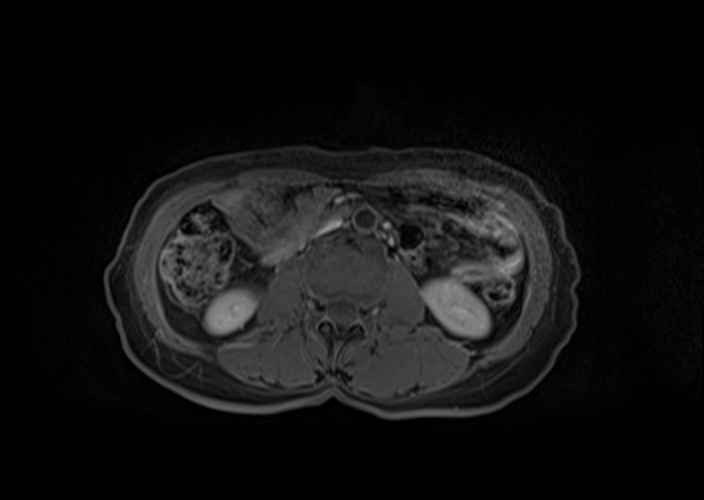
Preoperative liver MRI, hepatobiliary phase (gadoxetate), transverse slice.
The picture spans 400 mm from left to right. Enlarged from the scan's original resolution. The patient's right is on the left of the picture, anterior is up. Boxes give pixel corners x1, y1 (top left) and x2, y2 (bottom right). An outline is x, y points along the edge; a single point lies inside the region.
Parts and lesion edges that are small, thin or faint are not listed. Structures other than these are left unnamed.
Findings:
- Right paraspinal musculature: outline 296,328 304,340 315,334 327,350 323,367 316,369 315,375 307,381 264,381 238,373 220,359 220,350 230,344 255,344 270,338 283,338
- Left paraspinal musculature: outline 392,334 409,338 414,344 461,344 471,352 469,363 459,375 433,387 416,385 395,393 374,393 356,387 346,363 348,348 352,344 369,344 375,352 380,342 389,340